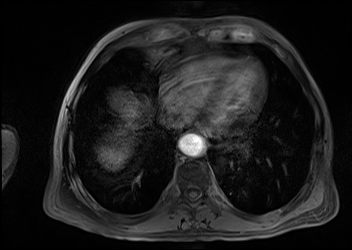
Liver MRI in the hepatobiliary phase after gadoxetic acid, axial image.
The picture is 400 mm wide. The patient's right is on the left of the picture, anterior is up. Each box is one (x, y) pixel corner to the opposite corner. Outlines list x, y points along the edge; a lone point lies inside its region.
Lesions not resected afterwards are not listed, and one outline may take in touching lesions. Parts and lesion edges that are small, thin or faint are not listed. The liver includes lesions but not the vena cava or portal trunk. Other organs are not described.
The liver occupies (103, 147) to (129, 167).
No resected lesion lies on this slice.